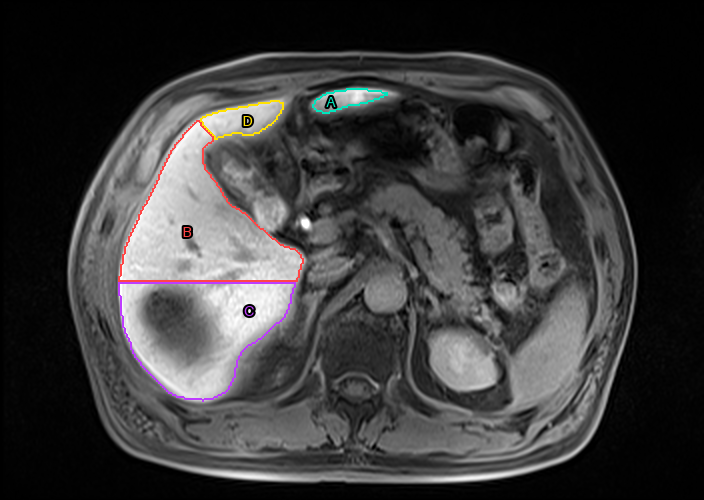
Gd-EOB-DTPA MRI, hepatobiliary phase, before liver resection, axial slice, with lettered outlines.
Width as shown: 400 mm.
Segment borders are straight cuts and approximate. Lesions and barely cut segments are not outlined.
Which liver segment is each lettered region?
A: segment III
B: segment V
C: segment VI
D: segment IV